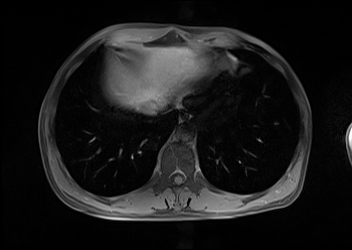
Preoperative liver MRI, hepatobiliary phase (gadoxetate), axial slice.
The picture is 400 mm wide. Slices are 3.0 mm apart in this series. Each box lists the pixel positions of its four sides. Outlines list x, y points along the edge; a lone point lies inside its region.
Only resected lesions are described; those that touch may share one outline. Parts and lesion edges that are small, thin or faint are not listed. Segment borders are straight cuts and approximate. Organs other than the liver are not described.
Segment II (left lateral section, superior): (172, 65). Segment IV (left medial section) lies at (145, 80). Segment VIII (right anterior section, superior): (122, 87).
No resected lesion lies on this slice.